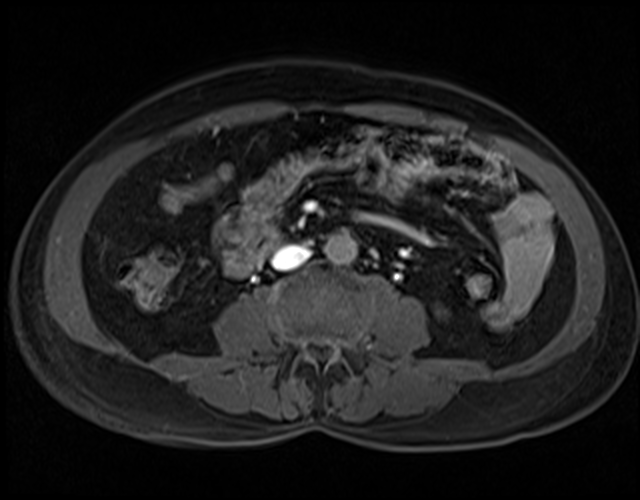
Liver MRI in the hepatobiliary phase after gadoxetic acid, axial image.
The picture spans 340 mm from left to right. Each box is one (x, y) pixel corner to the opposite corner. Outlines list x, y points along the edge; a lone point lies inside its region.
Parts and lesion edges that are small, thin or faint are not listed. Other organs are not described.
Right paraspinal muscle group: (190, 366) to (311, 419). The left paraspinal muscle group is seen at (332, 362) to (449, 421).